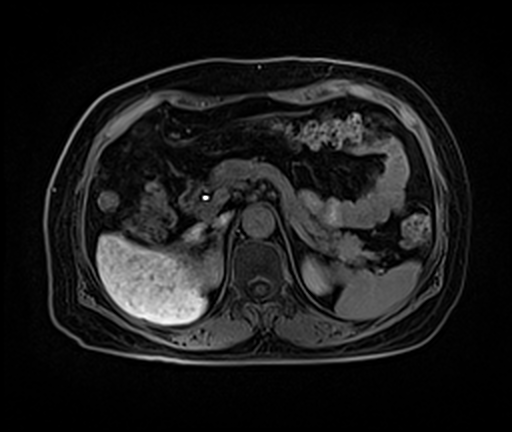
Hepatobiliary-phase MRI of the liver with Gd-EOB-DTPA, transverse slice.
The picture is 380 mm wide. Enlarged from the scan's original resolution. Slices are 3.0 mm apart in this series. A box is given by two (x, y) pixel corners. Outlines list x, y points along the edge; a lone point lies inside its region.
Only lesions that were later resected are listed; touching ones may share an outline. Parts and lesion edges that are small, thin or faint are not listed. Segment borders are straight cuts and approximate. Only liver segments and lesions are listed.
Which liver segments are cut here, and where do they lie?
Segment V is seen at outline (102, 236) (117, 236) (140, 248) (169, 254) (179, 259) (102, 279) (96, 257) (98, 240). Segment VI: outline (174, 260) (179, 260) (185, 266) (199, 295) (205, 300) (203, 311) (195, 319) (185, 323) (156, 323) (128, 313) (114, 301) (102, 281) (104, 278).